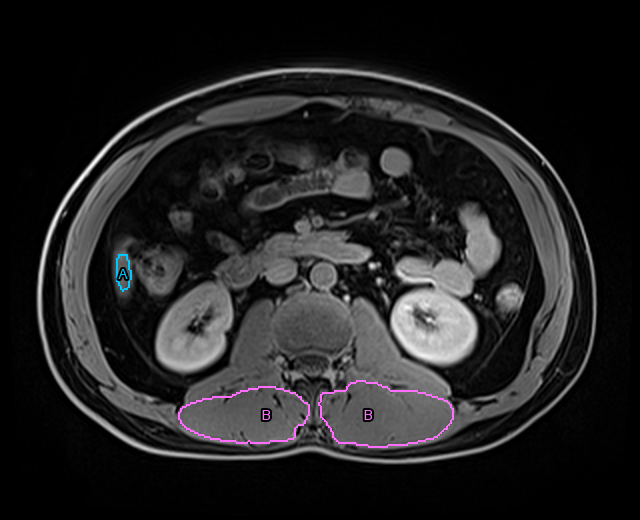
Gadoxetic acid (Gd-EOB-DTPA) enhanced liver MRI, hepatobiliary phase, axial slice, with regions outlined and lettered.
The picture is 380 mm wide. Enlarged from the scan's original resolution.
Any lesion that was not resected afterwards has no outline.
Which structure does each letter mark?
A: liver
B: paraspinal muscle group (erector spinae)